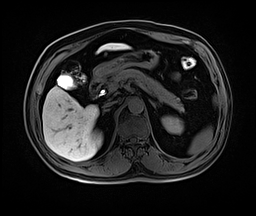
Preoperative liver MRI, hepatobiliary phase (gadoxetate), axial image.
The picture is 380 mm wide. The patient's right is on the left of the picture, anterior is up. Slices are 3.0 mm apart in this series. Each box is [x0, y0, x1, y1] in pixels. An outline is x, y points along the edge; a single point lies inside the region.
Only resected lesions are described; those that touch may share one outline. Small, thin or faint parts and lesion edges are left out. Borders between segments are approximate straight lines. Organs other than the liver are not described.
{"S3": "outline 107,43 122,43 128,45 132,49 104,49 96,54 97,50 102,45", "S5": "outline 55,86 59,86 64,89 78,104 84,108 89,104 95,105 99,110 98,116 92,119 43,128 43,100 49,94 50,90", "S6": "outline 93,119 96,119 96,121 91,127 95,128 100,132 101,140 99,145 96,148 94,154 88,159 68,160 59,155 45,141 45,128"}
This slice passes through no resected lesion.